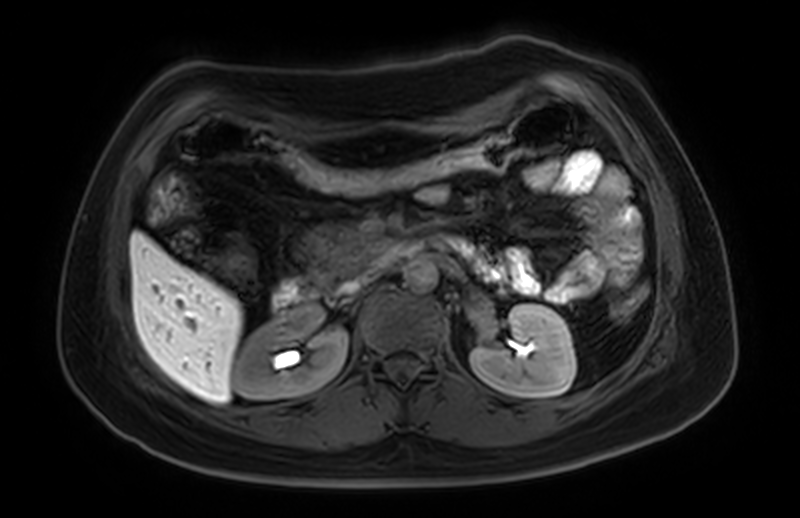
Liver MRI in the hepatobiliary phase after gadoxetic acid, axial slice.
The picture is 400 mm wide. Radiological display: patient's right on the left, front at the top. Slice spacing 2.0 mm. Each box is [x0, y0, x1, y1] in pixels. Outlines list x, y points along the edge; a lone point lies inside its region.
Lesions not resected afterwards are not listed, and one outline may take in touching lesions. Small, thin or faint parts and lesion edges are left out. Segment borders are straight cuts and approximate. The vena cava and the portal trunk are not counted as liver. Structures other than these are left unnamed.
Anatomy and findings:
- Liver: outline 134,232 149,238 176,264 207,280 235,302 239,333 229,364 227,399 206,399 184,387 144,347 132,301 130,238
- Right paraspinal muscle group (erector spinae): outline 356,386 363,386 364,406 375,408 384,390 393,394 399,404 397,415 384,421 381,433 367,443 338,443 318,449 260,433 248,425 250,416 262,412 309,414 324,400
- Left paraspinal muscle group (erector spinae): outline 448,378 469,386 490,412 513,412 525,422 534,412 553,410 557,423 513,447 466,445 455,435 438,439 428,429 428,420 418,421 412,410 426,392 433,394 436,404 443,404
No lesion that was later resected is cut by this slice.